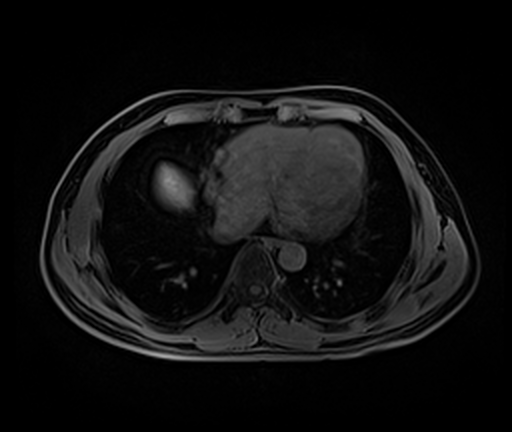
Liver MRI in the hepatobiliary phase after gadoxetic acid, axial slice.
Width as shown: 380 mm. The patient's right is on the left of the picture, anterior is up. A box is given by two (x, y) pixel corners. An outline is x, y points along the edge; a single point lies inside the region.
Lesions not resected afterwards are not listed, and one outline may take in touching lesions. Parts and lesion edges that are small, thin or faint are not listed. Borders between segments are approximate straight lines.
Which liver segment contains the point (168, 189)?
Segment VIII.
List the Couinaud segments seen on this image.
Segments IV and VIII.